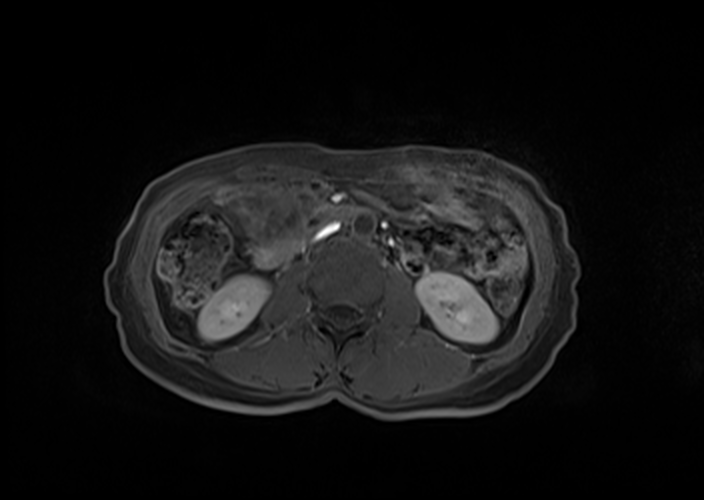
Hepatobiliary-phase MRI of the liver with Gd-EOB-DTPA, transverse slice.
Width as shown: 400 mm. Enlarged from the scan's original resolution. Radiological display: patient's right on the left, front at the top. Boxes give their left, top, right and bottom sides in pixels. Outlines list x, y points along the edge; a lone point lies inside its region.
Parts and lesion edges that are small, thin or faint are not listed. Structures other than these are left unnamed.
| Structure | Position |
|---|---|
| right paraspinal musculature | left=218, top=334, right=333, bottom=387 |
| left paraspinal musculature | left=344, top=342, right=471, bottom=397 |